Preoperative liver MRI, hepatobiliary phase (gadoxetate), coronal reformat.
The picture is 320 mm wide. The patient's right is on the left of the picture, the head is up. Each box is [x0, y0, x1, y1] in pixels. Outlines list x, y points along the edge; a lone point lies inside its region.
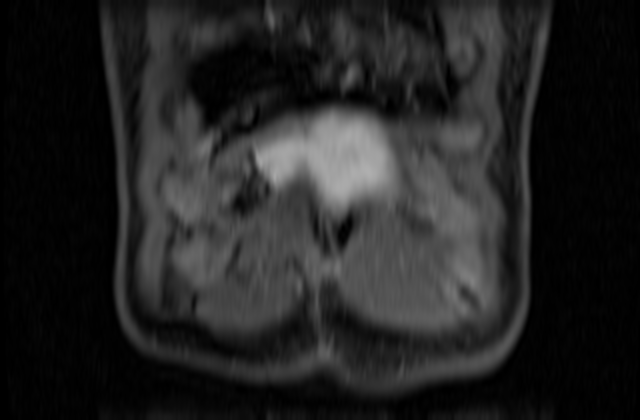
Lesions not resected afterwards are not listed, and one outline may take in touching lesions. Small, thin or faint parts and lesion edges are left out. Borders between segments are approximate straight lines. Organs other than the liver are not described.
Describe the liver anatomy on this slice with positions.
Couinaud segment II: outline 327,112 338,112 341,119 370,119 373,126 379,127 379,139 290,139 291,133 308,133 314,120 324,119. Couinaud segment III is seen at outline 275,140 382,140 391,162 391,180 384,188 371,188 368,195 355,195 352,202 325,202 308,174 293,174 290,181 271,181 264,173 258,159 260,148 272,147.
No lesion that was later resected is cut by this slice.